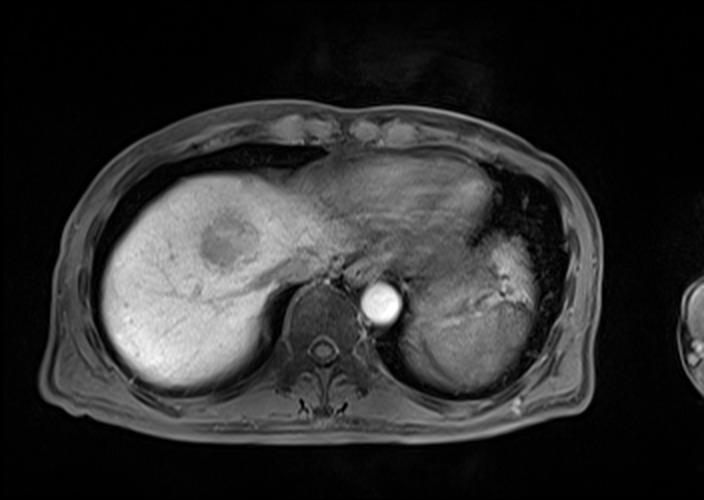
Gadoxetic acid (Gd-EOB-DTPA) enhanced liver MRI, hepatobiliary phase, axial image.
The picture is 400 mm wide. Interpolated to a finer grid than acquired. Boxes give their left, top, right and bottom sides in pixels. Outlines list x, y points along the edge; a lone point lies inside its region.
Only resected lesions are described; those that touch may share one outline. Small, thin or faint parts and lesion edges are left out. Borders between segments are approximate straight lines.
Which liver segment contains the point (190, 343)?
Segment 7.
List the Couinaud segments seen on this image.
Segments 4, 7 and 8.
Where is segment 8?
Outline (144, 210) (277, 252) (281, 259) (257, 281) (117, 333) (108, 333) (102, 319) (102, 302) (110, 262) (132, 224) (142, 219).
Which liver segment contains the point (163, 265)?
Segment 8.
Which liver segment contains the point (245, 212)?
Segment 4.
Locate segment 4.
Outline (206, 178) (257, 184) (297, 212) (303, 222) (303, 233) (283, 253) (278, 253) (146, 211) (182, 184).
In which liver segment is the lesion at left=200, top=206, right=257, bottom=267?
Segments 4 and 8.
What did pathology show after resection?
Hepatocellular carcinoma.